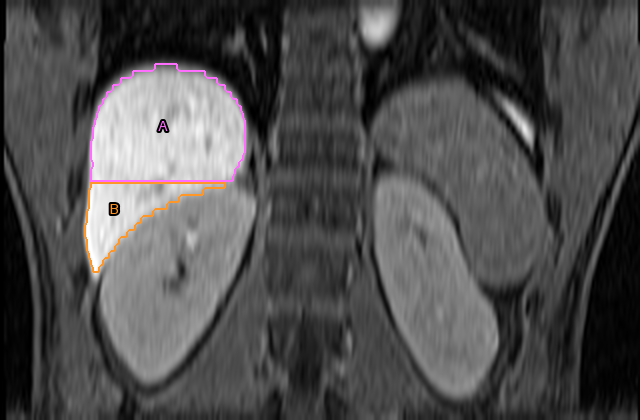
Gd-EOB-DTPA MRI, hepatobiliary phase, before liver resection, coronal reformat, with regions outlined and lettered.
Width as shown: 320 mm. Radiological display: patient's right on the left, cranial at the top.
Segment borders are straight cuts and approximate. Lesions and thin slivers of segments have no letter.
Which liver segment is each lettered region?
A: segment VII
B: segment VI